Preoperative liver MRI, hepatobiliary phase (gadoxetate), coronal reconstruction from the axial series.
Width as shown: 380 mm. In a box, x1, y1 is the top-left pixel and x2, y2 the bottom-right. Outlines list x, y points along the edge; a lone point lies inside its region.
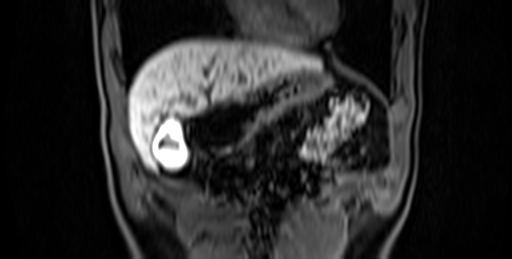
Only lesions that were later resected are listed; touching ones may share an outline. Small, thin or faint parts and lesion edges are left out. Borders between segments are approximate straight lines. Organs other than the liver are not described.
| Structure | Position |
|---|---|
| segment II | outline 227,40 268,40 271,45 299,49 309,57 317,57 319,67 304,68 302,72 285,72 282,76 224,76 228,67 |
| segment III | outline 223,77 273,77 273,79 267,80 264,84 259,84 256,88 251,88 242,96 231,96 228,100 212,100 212,93 |
| segment IV | outline 179,40 224,40 227,67 211,93 211,100 201,112 161,112 158,116 140,92 138,74 150,57 166,49 168,45 176,45 |
| segment V | outline 131,93 140,93 145,98 147,104 151,106 153,112 157,114 157,124 151,134 151,140 149,142 148,165 146,164 142,154 138,152 134,144 134,138 130,132 |
No resected lesion lies on this slice.